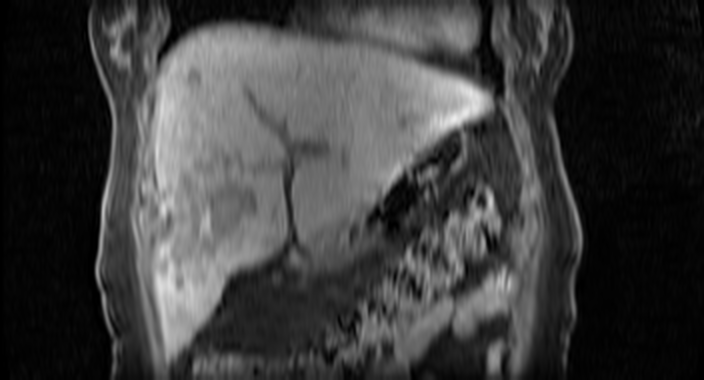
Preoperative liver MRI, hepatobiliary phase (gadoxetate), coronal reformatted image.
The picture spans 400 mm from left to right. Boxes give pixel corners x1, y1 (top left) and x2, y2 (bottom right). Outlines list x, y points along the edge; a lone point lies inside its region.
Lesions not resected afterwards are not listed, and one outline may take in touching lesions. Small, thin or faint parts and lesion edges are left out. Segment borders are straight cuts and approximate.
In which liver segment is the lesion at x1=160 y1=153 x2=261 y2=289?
Couinaud segments IV and V.
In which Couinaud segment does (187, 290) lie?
Couinaud segment V.
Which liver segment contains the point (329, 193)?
Couinaud segment III.
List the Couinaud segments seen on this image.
Couinaud segments II, III, IV, V and VIII.
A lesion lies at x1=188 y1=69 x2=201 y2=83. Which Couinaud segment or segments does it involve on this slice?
Couinaud segment VIII.
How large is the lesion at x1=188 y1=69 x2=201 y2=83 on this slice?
About 10 mm.